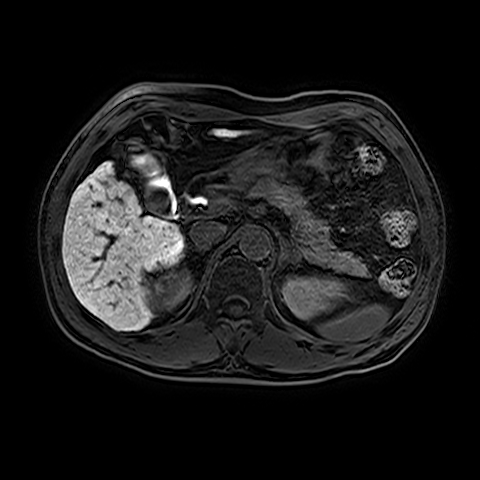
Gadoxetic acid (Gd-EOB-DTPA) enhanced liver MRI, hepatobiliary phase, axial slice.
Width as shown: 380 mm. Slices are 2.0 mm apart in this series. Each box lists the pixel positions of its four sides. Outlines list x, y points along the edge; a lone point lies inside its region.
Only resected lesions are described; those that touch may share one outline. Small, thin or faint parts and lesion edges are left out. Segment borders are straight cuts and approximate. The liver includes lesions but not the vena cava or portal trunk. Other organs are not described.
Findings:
- Liver: outline (105, 162) (111, 164) (115, 179) (128, 186) (133, 192) (140, 208) (139, 216) (155, 218) (172, 225) (180, 238) (181, 246) (177, 259) (173, 263) (146, 270) (143, 274) (145, 302) (151, 316) (147, 323) (138, 329) (115, 329) (85, 307) (73, 291) (63, 260) (63, 233) (72, 195) (77, 187) and outline (217, 129) (226, 129) (227, 130) (231, 130) (232, 131) (239, 131) (241, 132) (235, 136) (222, 136) (221, 135) (217, 135) (214, 133) (214, 131)
- Spleen: outline (373, 304) (386, 308) (386, 320) (380, 328) (375, 329) (363, 339) (331, 339) (320, 334) (317, 330) (317, 326) (320, 323) (326, 323) (331, 319) (340, 319) (358, 309) (366, 308)
No lesion that was later resected is cut by this slice.